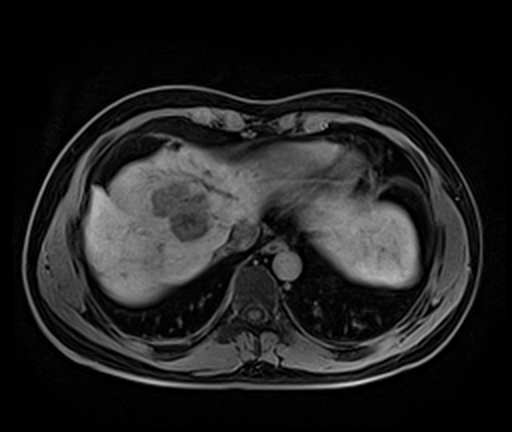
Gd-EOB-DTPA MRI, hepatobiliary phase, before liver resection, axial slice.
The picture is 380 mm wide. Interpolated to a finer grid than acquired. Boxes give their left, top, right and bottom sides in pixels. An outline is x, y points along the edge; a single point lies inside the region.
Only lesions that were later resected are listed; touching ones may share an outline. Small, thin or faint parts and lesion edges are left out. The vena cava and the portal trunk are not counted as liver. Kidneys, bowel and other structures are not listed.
The liver lies at left=84, top=148, right=259, bottom=303 and left=302, top=200, right=419, bottom=287. The liver lesion lies at left=152, top=186, right=207, bottom=241, 50 mm across on this slice, hypointense to the surrounding liver.